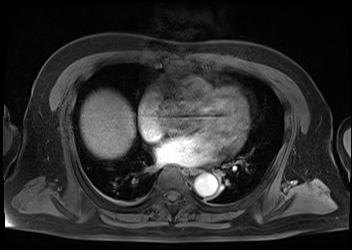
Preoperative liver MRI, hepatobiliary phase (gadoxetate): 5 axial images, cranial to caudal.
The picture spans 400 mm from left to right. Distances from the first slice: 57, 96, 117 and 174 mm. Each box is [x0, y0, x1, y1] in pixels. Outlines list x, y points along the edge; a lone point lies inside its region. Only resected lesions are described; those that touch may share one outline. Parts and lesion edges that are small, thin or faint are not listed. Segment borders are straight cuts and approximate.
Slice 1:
Shows segments IV, VII and VIII.
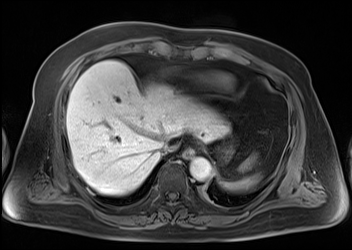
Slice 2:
Shows segments II, IV, VII and VIII.
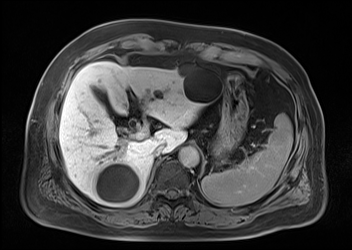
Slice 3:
Shows segments I, II, IV, V and VI. Lesion at [178, 62, 222, 103], in segment II, measuring 58 mm on this slice, hypointense relative to the liver.
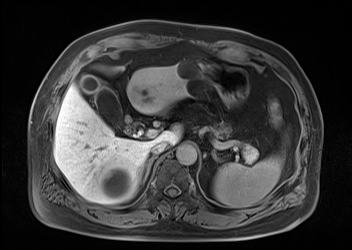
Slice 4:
Shows segments I, III, V and VI. Lesion at [176, 62, 212, 98], located in segment III, longest diameter 50 mm here, hypointense to the surrounding liver.
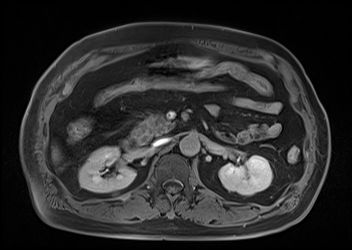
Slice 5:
Shows segment VI.
Overall: lesion in segments II and III, up to 58 mm across; later resected. Histology of the resected specimen: hepatic cyst.